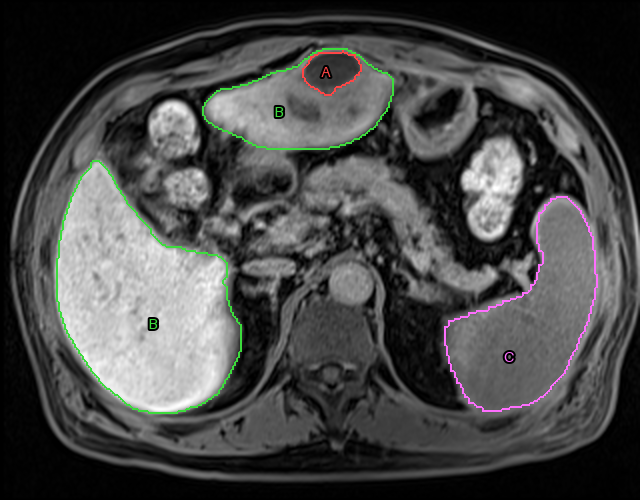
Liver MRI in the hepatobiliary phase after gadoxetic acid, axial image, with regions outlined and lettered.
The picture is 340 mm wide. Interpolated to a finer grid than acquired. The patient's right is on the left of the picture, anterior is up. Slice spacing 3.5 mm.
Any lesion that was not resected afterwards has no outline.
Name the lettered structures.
A: liver lesion (later resected)
B: liver
C: spleen